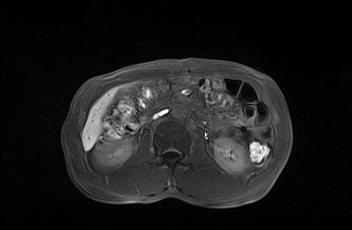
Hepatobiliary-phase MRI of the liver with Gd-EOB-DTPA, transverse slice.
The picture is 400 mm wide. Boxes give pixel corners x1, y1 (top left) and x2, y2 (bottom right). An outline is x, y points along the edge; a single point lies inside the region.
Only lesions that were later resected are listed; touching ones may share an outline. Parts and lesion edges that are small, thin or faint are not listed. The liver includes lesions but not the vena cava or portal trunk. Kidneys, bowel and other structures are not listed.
The liver is seen at outline 125,83 130,83 130,84 126,87 118,88 115,91 111,100 101,115 96,140 88,151 85,151 83,147 81,134 92,106 105,92 112,87 116,87. Right paraspinal muscle group: outline 144,165 146,165 151,170 165,170 167,172 168,175 166,181 159,192 144,194 138,191 135,194 123,194 115,191 108,185 108,177. The left paraspinal muscle group lies at outline 197,169 208,169 219,175 237,179 242,183 242,187 237,192 224,197 197,197 183,193 178,186 175,172 179,170 188,170 190,173 192,173.